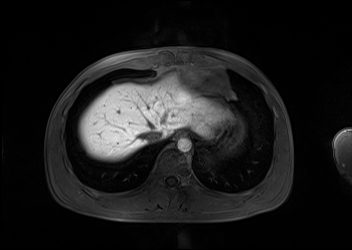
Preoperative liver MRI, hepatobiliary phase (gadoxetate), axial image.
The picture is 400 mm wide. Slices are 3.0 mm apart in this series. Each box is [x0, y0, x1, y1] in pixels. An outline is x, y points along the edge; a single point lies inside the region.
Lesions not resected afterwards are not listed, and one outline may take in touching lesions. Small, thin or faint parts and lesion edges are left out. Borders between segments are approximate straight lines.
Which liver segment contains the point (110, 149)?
S7.
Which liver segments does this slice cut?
S1, S2, S4, S7 and S8.
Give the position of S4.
Outline 167,75 171,75 173,77 173,87 163,129 158,131 155,130 145,115 137,108 117,84 131,83 149,86.
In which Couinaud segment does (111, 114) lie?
S8.
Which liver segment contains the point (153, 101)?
S4.